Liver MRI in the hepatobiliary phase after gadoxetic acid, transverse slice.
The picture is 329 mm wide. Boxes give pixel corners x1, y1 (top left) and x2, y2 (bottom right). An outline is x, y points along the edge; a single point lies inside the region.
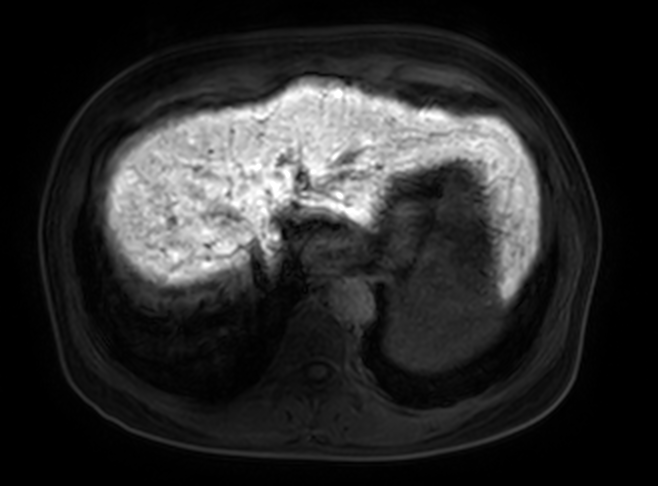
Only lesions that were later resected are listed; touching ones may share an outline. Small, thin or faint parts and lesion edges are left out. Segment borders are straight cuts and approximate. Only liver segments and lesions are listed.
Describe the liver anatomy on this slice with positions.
Couinaud segment I is seen at outline 268,220 279,222 279,237 281,238 281,263 269,271 260,255 258,240 254,237 256,228. Couinaud segment II is seen at outline 304,78 339,80 450,116 495,112 515,126 539,184 539,247 509,299 498,289 490,188 467,165 402,171 381,190 373,231 347,217 276,205 248,104 263,106. Couinaud segment IV is seen at outline 232,106 249,106 271,193 275,205 283,212 279,214 281,221 262,221 255,233 126,141 136,132 166,120. Couinaud segment VII occupies outline 242,250 245,250 249,257 239,267 231,271 224,271 213,279 191,285 160,287 144,281 134,273 174,264 231,256. Couinaud segment VIII occupies outline 124,142 251,232 253,245 231,255 132,271 114,251 102,223 104,170.
No lesion that was later resected is cut by this slice.